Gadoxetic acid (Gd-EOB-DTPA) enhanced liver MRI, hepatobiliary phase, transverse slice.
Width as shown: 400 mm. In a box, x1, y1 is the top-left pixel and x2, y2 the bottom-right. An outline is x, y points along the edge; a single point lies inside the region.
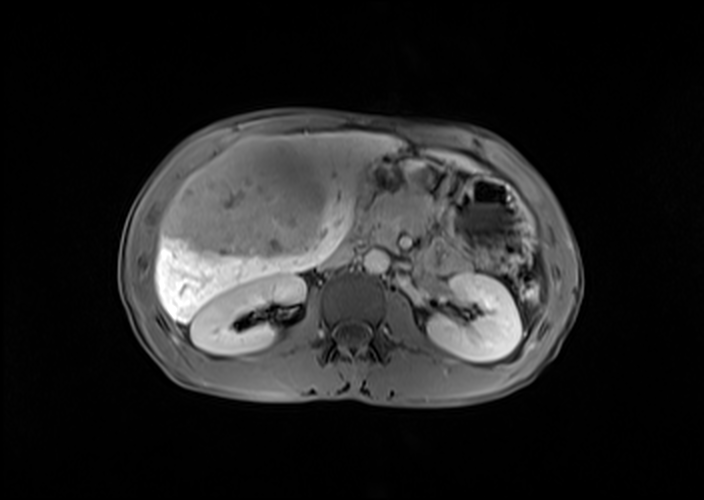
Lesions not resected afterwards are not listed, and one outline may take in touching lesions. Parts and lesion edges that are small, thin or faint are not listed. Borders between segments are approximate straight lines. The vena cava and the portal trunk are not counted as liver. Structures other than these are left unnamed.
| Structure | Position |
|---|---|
| liver | box x1=156 y1=130 x2=407 y2=323 and outline 422,148 447,148 448,150 457,150 458,152 465,154 468,158 471,158 474,162 477,162 483,168 485,173 472,173 471,171 454,169 449,163 446,163 437,157 432,157 431,155 422,153 |
| right paraspinal muscle group | (300, 372) |
| left paraspinal muscle group | x1=360 y1=352 x2=497 y2=399 |
| lesion | x1=168 y1=138 x2=327 y2=255; lying in segments 4, 5 and 6; 91 mm across on this slice; hypointense relative to the liver |